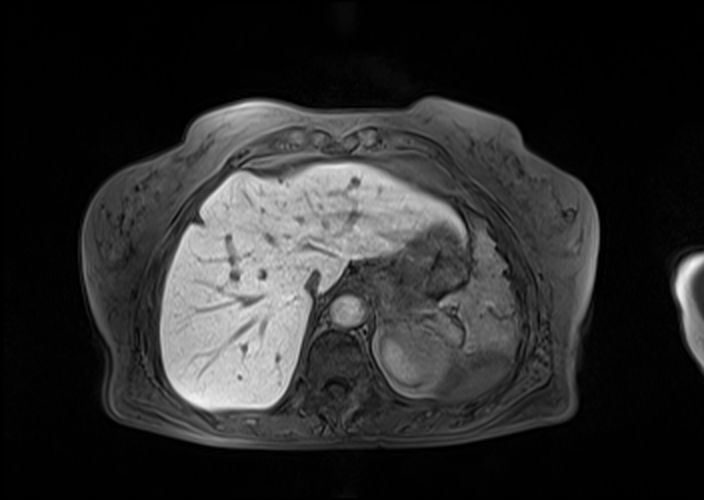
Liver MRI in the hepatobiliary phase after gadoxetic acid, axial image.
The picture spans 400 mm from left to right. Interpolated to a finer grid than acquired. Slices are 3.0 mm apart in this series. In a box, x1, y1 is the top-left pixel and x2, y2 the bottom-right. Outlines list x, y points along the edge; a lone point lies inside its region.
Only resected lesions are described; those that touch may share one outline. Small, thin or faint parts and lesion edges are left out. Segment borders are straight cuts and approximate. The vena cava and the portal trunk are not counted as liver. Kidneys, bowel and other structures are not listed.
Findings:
- Liver: outline 338,162 373,164 449,206 463,233 434,223 404,237 399,247 344,259 347,267 323,293 318,293 320,270 310,269 303,278 311,301 297,367 273,403 204,407 184,399 160,349 162,290 178,240 190,224 204,225 198,215 202,204 232,172 283,180 308,164
- Spleen: outline 498,360 505,362 501,375 492,377 485,382 485,385 468,389 461,395 454,393 454,390 468,377 468,374 484,366 493,366
No lesion that was later resected is cut by this slice.